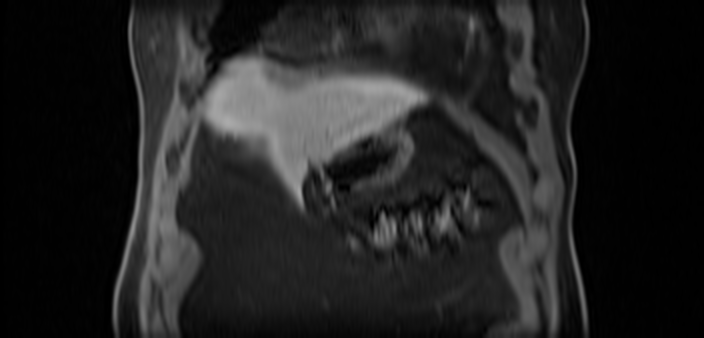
Hepatobiliary-phase MRI of the liver with Gd-EOB-DTPA, coronal reformat.
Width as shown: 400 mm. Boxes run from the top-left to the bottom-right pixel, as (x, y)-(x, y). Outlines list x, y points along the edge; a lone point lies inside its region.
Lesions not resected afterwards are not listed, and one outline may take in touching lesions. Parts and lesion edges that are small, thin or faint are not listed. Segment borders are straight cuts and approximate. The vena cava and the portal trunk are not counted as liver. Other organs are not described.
The liver lies at outline (233, 58) (262, 58) (265, 72) (280, 79) (283, 90) (350, 74) (425, 93) (399, 120) (361, 136) (348, 152) (310, 164) (301, 180) (301, 199) (291, 200) (286, 186) (292, 180) (276, 172) (276, 154) (267, 142) (243, 142) (214, 130) (204, 96).